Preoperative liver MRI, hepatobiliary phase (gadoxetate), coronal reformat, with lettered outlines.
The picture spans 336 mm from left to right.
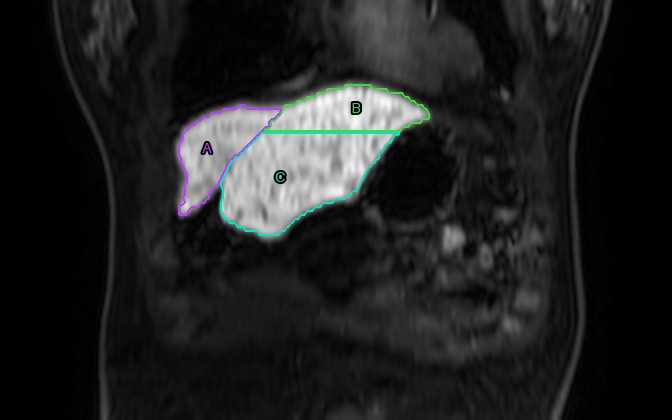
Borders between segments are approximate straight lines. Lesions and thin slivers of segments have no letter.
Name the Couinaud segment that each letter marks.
A: segment IV
B: segment II
C: segment III